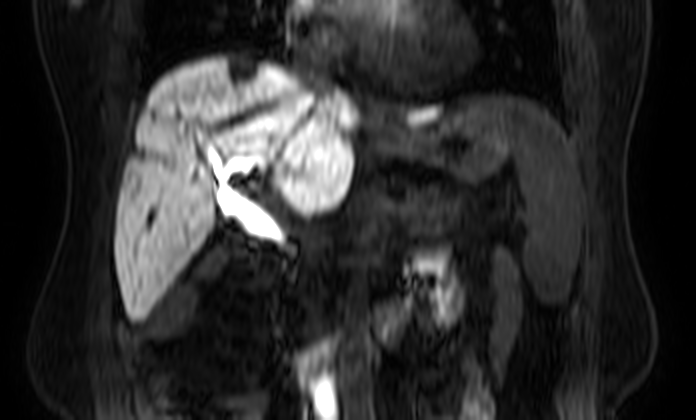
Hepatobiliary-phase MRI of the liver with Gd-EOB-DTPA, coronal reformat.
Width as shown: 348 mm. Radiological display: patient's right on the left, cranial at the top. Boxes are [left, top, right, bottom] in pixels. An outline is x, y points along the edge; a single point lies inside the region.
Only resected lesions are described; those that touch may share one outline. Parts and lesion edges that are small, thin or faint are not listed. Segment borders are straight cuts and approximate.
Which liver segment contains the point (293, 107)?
Segment IV.
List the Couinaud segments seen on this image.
Segments I, II, IV, V and VIII.
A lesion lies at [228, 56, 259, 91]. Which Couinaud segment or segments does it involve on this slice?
Segment VIII.
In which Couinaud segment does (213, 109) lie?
Segment VIII.
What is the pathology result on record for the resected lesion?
Hepatocellular carcinoma.